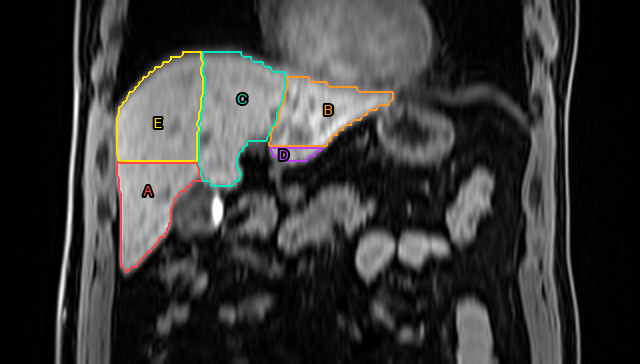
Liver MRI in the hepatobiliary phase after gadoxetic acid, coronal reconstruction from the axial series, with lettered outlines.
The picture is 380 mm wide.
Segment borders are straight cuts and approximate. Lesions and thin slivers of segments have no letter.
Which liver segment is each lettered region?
A: segment V
B: segment II
C: segment IV
D: segment III
E: segment VIII